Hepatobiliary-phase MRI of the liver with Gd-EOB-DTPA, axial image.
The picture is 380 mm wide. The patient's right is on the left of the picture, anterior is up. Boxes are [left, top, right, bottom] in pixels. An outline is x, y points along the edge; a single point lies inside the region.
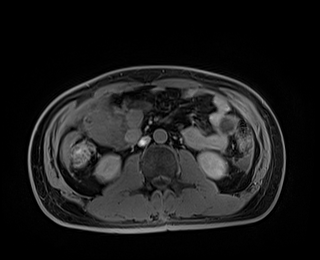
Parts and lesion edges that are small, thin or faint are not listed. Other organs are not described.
The right back muscle group (paraspinal) is seen at outline 110,194 141,196 148,203 157,196 159,211 153,215 151,213 149,217 152,220 148,221 145,218 106,220 88,210 91,201. The left back muscle group (paraspinal) occupies outline 199,189 212,194 232,195 239,200 239,208 228,214 204,215 202,213 193,213 192,216 176,216 174,212 167,210 169,198 177,200 186,190.